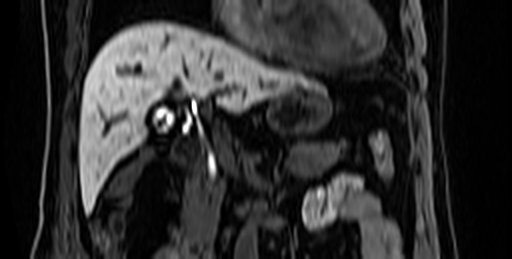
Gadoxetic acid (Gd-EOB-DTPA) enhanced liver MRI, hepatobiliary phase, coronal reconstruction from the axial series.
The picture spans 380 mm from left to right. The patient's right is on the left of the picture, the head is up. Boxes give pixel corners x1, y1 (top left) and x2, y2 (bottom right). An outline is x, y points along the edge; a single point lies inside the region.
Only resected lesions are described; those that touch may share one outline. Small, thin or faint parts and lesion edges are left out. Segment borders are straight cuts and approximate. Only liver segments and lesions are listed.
{"S2": "outline 217,40 231,45 233,49 239,49 241,53 247,53 249,57 253,57 261,65 267,65 269,69 291,69 293,73 300,73 303,77 318,81 323,87 214,88 216,82 212,61", "S3": "x1=216 y1=89 x2=283 y2=112", "S4": "x1=178 y1=24 x2=217 y2=96", "S5": "x1=80 y1=105 x2=147 y2=213", "S8": "x1=82 y1=20 x2=181 y2=105"}